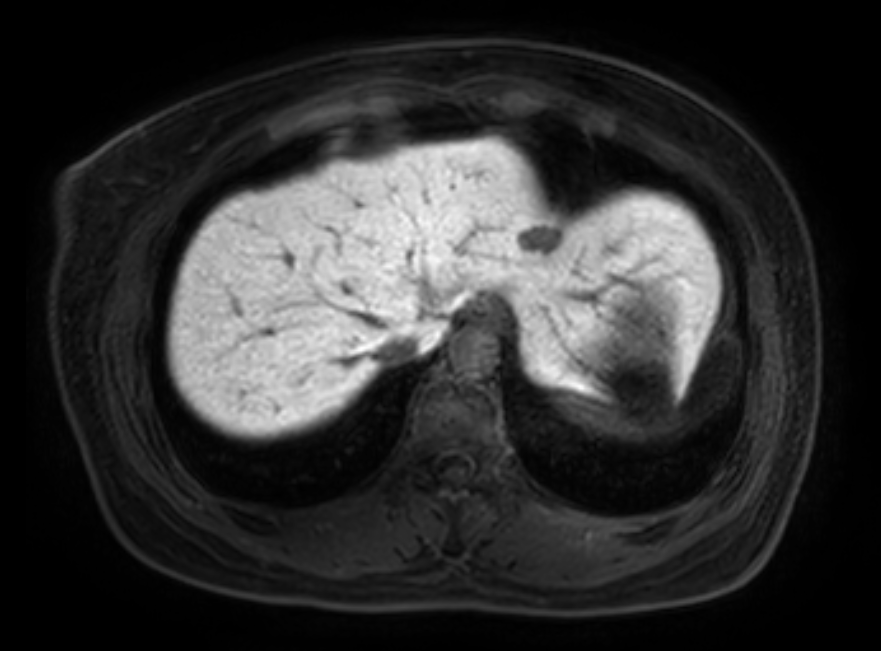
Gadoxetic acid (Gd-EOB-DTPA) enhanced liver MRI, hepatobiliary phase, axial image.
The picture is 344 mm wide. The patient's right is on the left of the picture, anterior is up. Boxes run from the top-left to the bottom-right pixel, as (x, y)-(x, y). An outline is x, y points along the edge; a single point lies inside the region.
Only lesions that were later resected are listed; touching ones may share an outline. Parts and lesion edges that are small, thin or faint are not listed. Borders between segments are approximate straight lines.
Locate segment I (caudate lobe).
Outline (427, 314) (442, 316) (447, 322) (447, 327) (439, 342) (432, 349) (421, 351) (416, 342) (402, 331) (408, 323).
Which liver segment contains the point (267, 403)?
Segment VII (right posterior section, superior).
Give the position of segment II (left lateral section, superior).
Outline (480, 139) (518, 154) (563, 220) (632, 194) (694, 218) (719, 296) (675, 403) (673, 322) (644, 295) (624, 297) (552, 382) (528, 369) (519, 318) (498, 289) (411, 317) (358, 162).
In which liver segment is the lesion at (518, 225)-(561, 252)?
Segment II.
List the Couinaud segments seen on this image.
Segments I, II, IV, VII and VIII.